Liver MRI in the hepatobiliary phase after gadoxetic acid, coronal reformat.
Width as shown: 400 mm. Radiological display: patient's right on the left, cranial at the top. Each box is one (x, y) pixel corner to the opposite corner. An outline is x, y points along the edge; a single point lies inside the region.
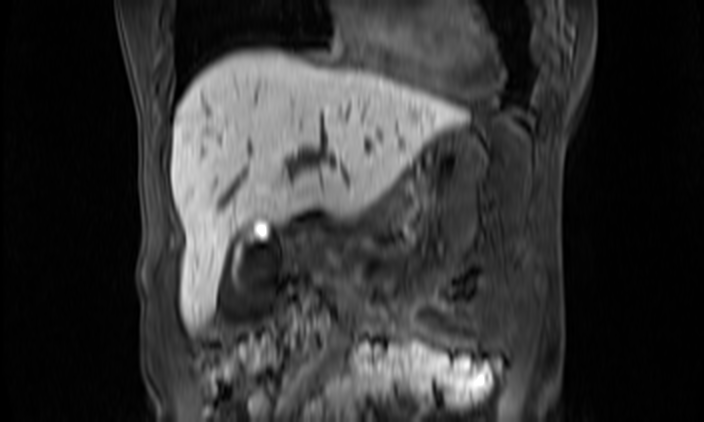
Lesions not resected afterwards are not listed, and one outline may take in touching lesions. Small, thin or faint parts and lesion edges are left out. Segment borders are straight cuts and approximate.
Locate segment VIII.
Outline 237,47 249,48 245,64 247,72 241,75 241,88 247,101 249,149 245,183 171,184 170,143 180,101 202,69 215,58 234,53.
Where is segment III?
Outline 313,158 408,158 409,162 393,188 387,189 372,205 367,205 356,215 341,215 338,221 331,221 326,210 321,210 318,205 308,205 308,201 302,199.
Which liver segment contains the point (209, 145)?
Segment VIII.
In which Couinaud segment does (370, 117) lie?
Segment II.
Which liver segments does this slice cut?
Segments II, III, IV, V and VIII.
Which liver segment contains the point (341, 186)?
Segment III.